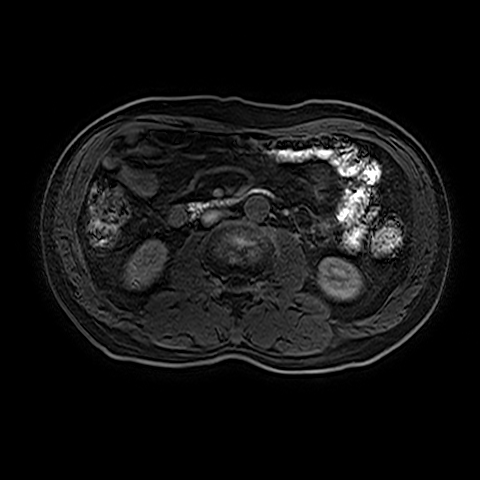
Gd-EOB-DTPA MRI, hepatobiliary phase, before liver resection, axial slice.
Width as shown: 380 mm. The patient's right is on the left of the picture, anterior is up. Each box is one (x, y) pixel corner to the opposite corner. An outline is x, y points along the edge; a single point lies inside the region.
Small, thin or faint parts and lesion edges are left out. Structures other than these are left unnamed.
Right paraspinal musculature: (141, 292) to (233, 346). Left paraspinal musculature: (242, 302) to (333, 355).